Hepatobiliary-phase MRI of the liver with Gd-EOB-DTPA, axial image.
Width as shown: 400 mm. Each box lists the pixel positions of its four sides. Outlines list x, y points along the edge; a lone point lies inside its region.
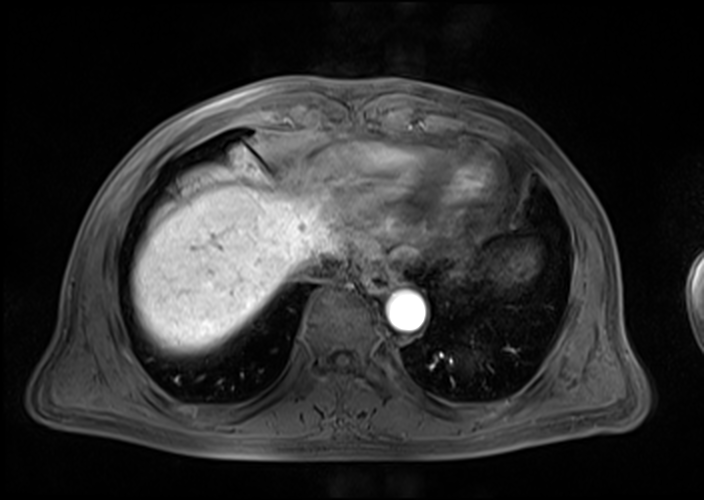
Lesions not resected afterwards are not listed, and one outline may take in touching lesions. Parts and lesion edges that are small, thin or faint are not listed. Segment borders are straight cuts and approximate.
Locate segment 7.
Outline (276, 286) (261, 307) (239, 327) (201, 349) (176, 351) (164, 347) (144, 325).
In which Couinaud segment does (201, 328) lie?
Segment 7.
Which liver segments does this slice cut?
Segments 4, 7 and 8.
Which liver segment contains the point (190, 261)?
Segment 8.
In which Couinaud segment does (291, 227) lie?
Segment 4.